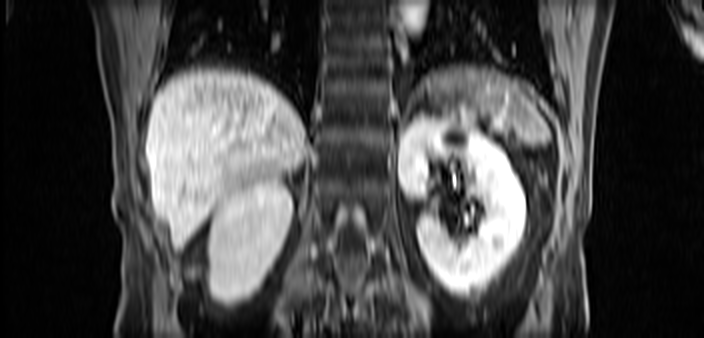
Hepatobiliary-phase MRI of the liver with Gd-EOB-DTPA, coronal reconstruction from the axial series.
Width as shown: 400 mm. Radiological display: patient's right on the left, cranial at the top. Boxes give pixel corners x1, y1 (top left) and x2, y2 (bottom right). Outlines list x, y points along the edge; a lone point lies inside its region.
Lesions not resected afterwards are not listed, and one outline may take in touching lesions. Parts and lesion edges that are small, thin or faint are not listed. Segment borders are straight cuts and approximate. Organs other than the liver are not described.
S6 is seen at outline 148,148 301,148 301,157 294,168 271,168 268,173 251,173 248,179 233,184 219,196 191,236 177,247 172,241 170,223 154,209. S7 is seen at outline 181,69 242,69 245,74 260,79 263,85 271,85 299,117 303,146 148,147 154,101.
This slice passes through no resected lesion.